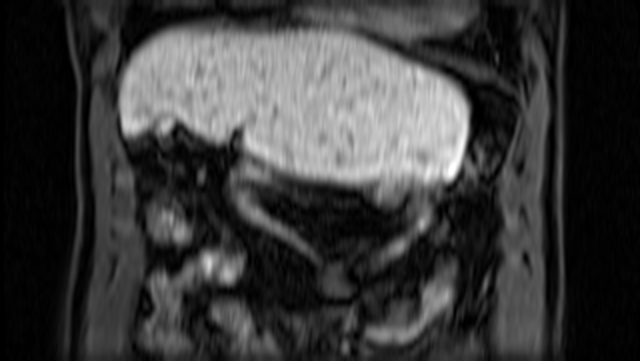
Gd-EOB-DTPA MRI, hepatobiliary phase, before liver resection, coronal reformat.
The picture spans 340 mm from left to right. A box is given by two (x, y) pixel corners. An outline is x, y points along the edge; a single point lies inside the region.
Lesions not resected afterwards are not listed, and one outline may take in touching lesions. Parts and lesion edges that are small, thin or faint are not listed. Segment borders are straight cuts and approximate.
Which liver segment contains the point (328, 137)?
Segment III (left lateral section, inferior).
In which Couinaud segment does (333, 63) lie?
Segment II (left lateral section, superior).
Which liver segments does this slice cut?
Segments II, III, IV and VIII.
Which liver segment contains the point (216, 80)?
Segment IV (left medial section).